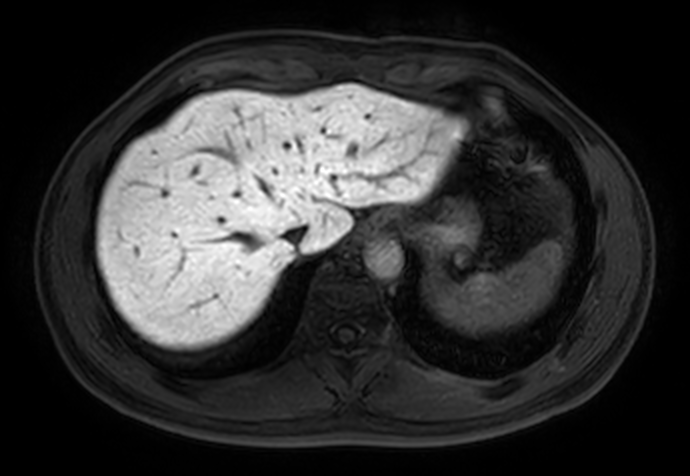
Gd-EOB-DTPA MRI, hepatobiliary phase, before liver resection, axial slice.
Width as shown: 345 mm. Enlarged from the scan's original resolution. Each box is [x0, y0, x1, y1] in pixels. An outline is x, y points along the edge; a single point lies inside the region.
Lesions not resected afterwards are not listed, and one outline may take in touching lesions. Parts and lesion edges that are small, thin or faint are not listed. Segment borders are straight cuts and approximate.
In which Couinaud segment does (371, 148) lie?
Segment II.
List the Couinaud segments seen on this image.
Segments I, II, IV, VII and VIII.